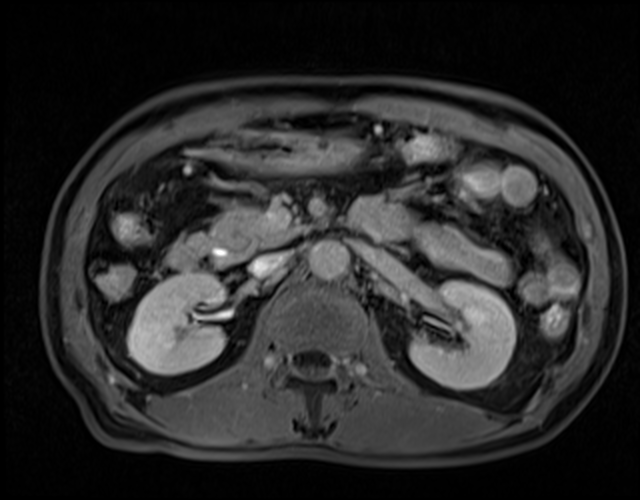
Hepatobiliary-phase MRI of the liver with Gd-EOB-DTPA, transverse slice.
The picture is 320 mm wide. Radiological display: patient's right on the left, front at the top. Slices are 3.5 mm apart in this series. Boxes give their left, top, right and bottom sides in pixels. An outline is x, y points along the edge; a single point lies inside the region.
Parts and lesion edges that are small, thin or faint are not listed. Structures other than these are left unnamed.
{"right paraspinal muscle group": "outline (254, 382) (295, 390) (303, 396) (307, 413) (293, 424) (295, 437) (198, 443) (172, 433) (150, 413) (152, 398) (189, 398) (212, 390) (243, 388)", "left paraspinal muscle group": "outline (366, 386) (479, 412) (485, 418) (485, 429) (423, 451) (354, 449) (330, 441) (332, 428) (320, 419) (324, 398)"}